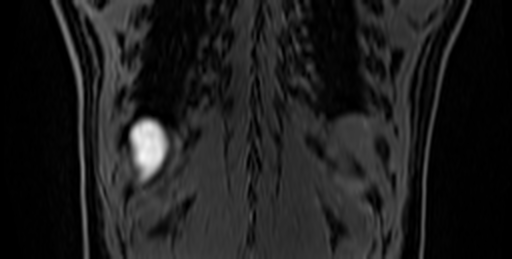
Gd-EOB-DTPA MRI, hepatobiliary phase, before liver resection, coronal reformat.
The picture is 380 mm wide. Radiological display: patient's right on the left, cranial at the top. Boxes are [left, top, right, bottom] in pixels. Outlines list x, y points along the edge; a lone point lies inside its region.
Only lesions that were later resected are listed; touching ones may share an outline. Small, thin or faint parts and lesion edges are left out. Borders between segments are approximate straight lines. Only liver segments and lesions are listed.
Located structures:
- Segment VI (right posterior section, inferior): outline 137,145 161,146 163,150 155,172 144,181 140,180 142,175 137,173 134,168 138,164 136,160 138,150 134,148
- Segment VII (right posterior section, superior): outline 141,121 150,121 157,136 161,138 161,140 165,142 165,144 164,145 139,145 138,144 138,126
No resected lesion lies on this slice.